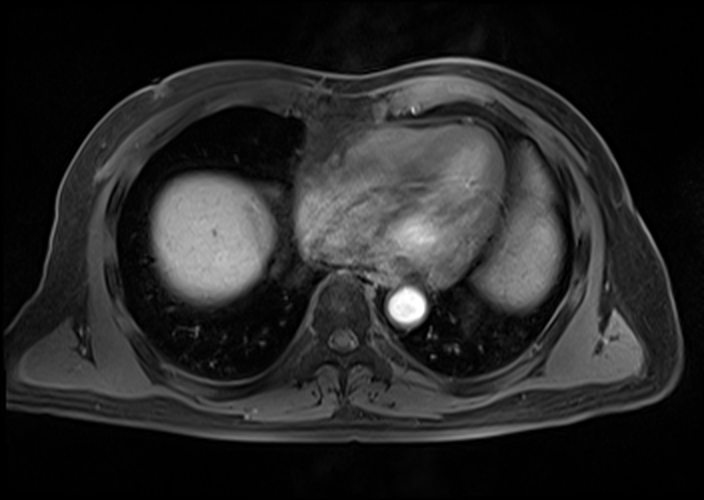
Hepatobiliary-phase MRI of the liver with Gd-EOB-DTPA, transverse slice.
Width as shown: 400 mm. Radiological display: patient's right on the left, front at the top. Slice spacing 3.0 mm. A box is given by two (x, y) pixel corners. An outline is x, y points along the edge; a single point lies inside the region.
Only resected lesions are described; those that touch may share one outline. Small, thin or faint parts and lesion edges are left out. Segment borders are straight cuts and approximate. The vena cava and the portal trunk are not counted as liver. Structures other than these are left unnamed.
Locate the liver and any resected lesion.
The liver occupies (156, 176)-(269, 297).